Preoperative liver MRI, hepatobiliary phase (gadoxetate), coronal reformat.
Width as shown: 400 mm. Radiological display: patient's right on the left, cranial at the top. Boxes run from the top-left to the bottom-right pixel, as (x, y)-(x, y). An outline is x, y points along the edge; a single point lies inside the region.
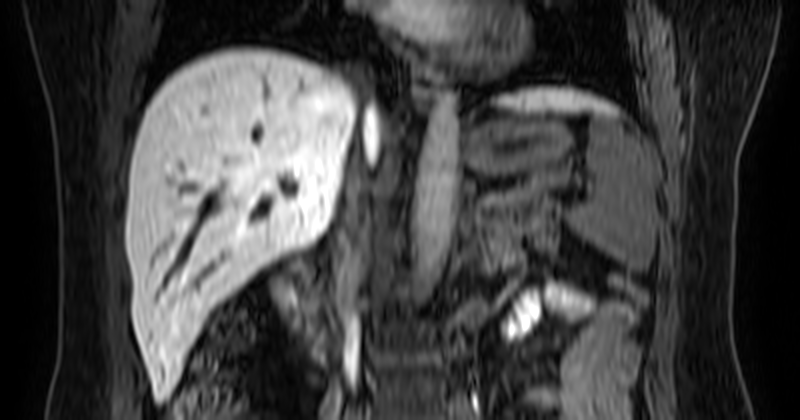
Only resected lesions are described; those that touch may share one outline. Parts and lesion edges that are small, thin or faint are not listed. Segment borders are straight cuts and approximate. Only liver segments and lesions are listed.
{"S1": "outline (369, 100) (375, 101) (379, 109) (377, 114) (381, 117) (381, 130) (377, 133) (381, 150) (377, 153) (377, 158) (374, 163) (366, 162) (364, 145) (360, 138) (360, 133) (364, 126) (362, 121) (366, 114)", "S2": "outline (523, 88) (578, 88) (618, 108) (617, 118) (598, 111) (517, 111) (498, 102) (507, 92) (520, 92)", "S5": "outline (132, 168) (337, 168) (339, 173) (329, 218) (319, 234) (259, 267) (209, 309) (181, 361) (177, 382) (164, 399) (154, 394) (132, 318) (134, 285) (126, 250)", "S8": "outline (223, 48) (270, 48) (296, 56) (326, 72) (345, 89) (353, 105) (353, 122) (338, 167) (132, 167) (146, 109) (162, 85) (193, 60)"}
No resected lesion lies on this slice.